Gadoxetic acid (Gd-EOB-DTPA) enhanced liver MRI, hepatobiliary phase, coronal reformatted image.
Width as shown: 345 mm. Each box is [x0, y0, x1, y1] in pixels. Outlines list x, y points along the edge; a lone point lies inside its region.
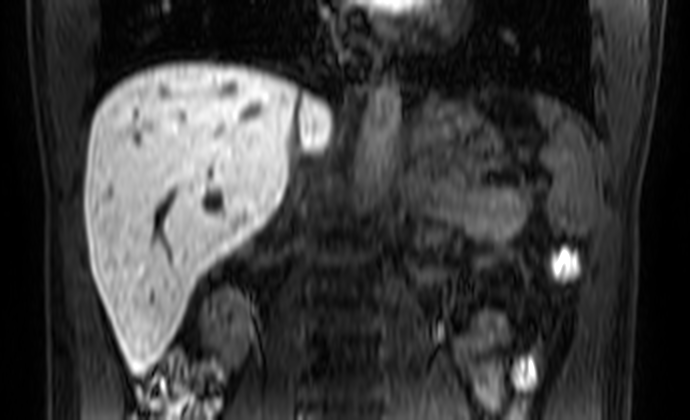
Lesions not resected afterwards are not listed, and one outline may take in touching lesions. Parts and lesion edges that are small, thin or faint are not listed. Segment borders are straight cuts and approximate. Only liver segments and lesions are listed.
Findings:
- Segment I: outline 307,96 320,100 331,117 329,138 320,151 309,151 302,138 300,113
- Segment VI: outline 88,168 285,168 279,202 258,227 199,273 171,338 152,363 128,362 94,278 84,210
- Segment VII: outline 187,60 232,64 280,80 291,89 293,106 286,167 88,167 94,117 114,89 159,64 184,64
No resected lesion lies on this slice.